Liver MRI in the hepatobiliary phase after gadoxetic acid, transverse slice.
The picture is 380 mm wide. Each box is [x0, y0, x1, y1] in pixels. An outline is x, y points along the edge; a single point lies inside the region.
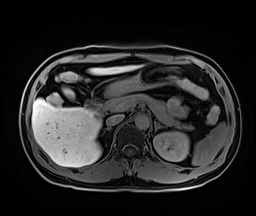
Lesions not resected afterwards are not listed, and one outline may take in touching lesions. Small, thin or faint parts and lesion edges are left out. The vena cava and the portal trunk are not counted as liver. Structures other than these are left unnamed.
Located structures:
- Liver: outline 38,98 45,100 54,107 84,108 97,114 100,118 100,123 98,127 99,136 96,141 101,146 101,155 88,163 78,166 63,164 54,159 53,157 41,146 34,131 32,122 34,109 33,103 and outline 138,64 147,64 147,65 139,67 132,71 107,76 93,76 84,72 87,67 122,67
- Spleen: outline 222,124 225,125 225,130 221,144 213,156 201,164 192,164 192,159 194,157 196,146 199,142 206,138 211,132